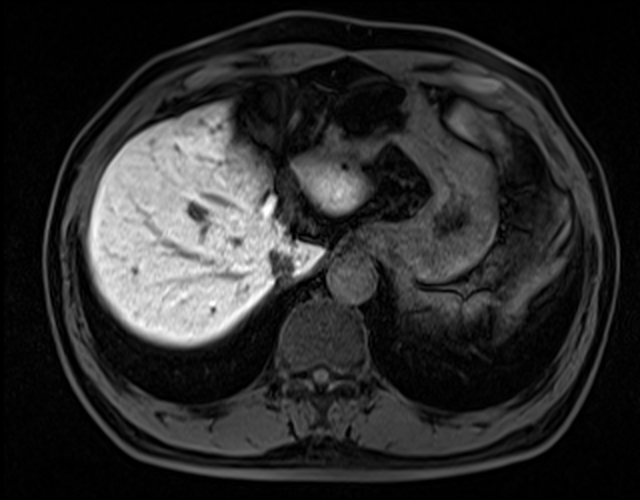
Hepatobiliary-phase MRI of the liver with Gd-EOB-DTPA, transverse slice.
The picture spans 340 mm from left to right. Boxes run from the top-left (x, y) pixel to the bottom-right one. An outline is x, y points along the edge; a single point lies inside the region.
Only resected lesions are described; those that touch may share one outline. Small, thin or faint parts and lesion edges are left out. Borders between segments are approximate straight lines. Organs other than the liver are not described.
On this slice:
- Segment 1: outline 292,236 298,240 303,240 312,246 321,246 325,250 325,253 299,277 294,275 294,270 296,269 294,267 294,260 289,255 284,255 280,251 282,242
- Segment 3: outline 316,148 349,152 361,160 375,186 373,195 361,207 338,217 322,211 308,197 290,171 290,160
- Segment 4: outline 222,100 229,100 239,108 231,137 246,160 265,170 261,207 285,226 281,235 231,191 224,189 156,125
- Segment 7: outline 88,268 271,268 273,281 225,337 195,349 176,349 130,331 98,295
- Segment 8: outline 152,124 224,190 285,238 271,254 269,267 84,267 84,240 96,186 114,154 134,134
No lesion that was later resected is cut by this slice.